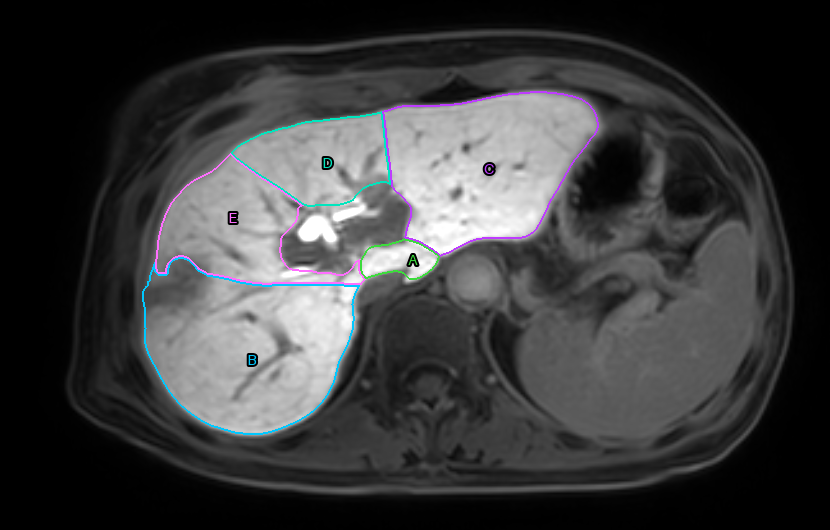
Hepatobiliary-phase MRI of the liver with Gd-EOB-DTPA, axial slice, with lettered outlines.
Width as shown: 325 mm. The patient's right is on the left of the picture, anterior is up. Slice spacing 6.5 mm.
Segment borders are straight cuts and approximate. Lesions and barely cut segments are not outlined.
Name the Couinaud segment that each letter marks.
A: Couinaud segment I
B: Couinaud segment VII
C: Couinaud segment II
D: Couinaud segment IV
E: Couinaud segment VIII